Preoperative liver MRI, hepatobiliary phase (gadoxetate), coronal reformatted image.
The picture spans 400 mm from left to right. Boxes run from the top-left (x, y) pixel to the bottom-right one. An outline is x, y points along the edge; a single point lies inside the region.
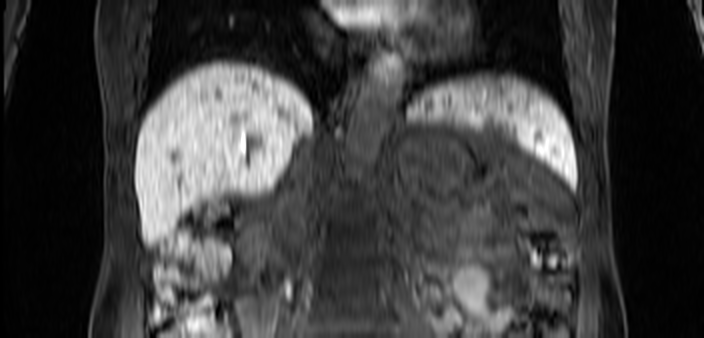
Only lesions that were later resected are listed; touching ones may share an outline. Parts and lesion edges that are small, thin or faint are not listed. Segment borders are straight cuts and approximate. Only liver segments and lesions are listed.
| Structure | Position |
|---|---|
| segment 2 | outline 459,74 518,74 548,95 565,120 408,120 406,112 418,104 423,90 440,85 443,79 456,79 |
| segment 3 | outline 455,121 566,121 575,154 575,188 560,173 555,173 550,163 543,163 532,152 525,152 516,136 503,136 500,131 477,131 474,126 455,126 |
| segment 6 | outline 146,121 310,121 311,130 301,131 295,138 285,167 265,194 242,194 240,189 205,194 202,200 195,200 187,207 170,237 159,237 154,247 145,247 136,188 136,154 |
| segment 7 | outline 201,63 254,63 265,74 274,74 277,79 284,79 287,85 293,85 309,107 309,120 146,120 148,112 158,104 170,85 183,74 198,69 |
This slice passes through no resected lesion.